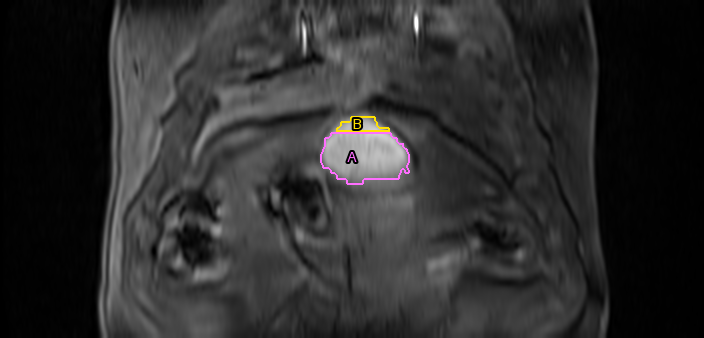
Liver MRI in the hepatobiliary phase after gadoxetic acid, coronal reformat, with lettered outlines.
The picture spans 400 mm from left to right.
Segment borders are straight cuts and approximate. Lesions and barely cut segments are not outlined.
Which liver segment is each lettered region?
A: segment III (left lateral section, inferior)
B: segment II (left lateral section, superior)